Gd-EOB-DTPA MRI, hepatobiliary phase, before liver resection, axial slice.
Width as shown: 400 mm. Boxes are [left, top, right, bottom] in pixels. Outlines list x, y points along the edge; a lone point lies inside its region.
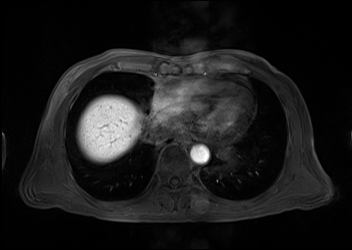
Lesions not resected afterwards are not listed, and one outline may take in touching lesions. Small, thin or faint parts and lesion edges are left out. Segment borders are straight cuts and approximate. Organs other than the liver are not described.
Couinaud segment IV is seen at (127, 107). Couinaud segment VII lies at (104, 153). Couinaud segment VIII lies at (102, 123).
This slice passes through no resected lesion.